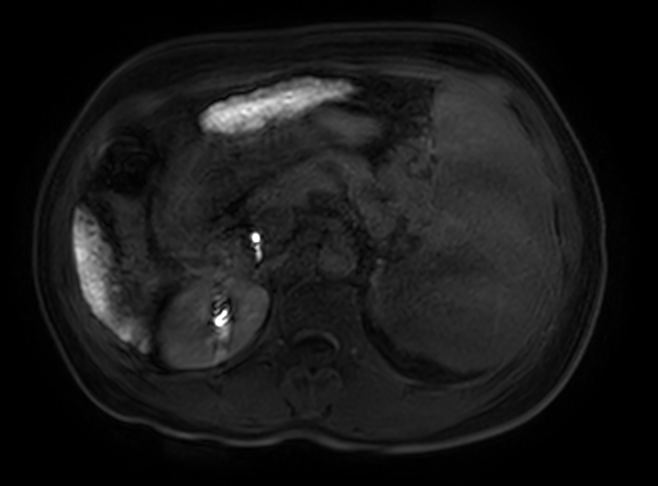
Hepatobiliary-phase MRI of the liver with Gd-EOB-DTPA, transverse slice.
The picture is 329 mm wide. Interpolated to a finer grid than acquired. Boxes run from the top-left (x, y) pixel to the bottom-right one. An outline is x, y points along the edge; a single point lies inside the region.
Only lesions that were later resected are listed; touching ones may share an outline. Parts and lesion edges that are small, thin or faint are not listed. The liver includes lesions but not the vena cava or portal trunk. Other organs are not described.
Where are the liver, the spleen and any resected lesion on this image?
Liver: outline 76,208 97,222 103,239 115,250 107,272 109,303 113,311 124,322 139,332 149,349 140,349 124,343 98,319 96,312 88,305 82,289 82,268 78,263 76,240 72,231 72,218 and outline 312,78 337,78 357,89 314,105 303,117 268,121 245,135 204,135 196,125 196,118 216,102. The spleen lies at outline 450,80 471,86 517,126 545,182 557,234 555,277 527,339 511,357 475,367 430,361 410,351 384,325 376,293 382,276 400,258 415,252 428,233 440,147 436,94.
No lesion that was later resected is cut by this slice.